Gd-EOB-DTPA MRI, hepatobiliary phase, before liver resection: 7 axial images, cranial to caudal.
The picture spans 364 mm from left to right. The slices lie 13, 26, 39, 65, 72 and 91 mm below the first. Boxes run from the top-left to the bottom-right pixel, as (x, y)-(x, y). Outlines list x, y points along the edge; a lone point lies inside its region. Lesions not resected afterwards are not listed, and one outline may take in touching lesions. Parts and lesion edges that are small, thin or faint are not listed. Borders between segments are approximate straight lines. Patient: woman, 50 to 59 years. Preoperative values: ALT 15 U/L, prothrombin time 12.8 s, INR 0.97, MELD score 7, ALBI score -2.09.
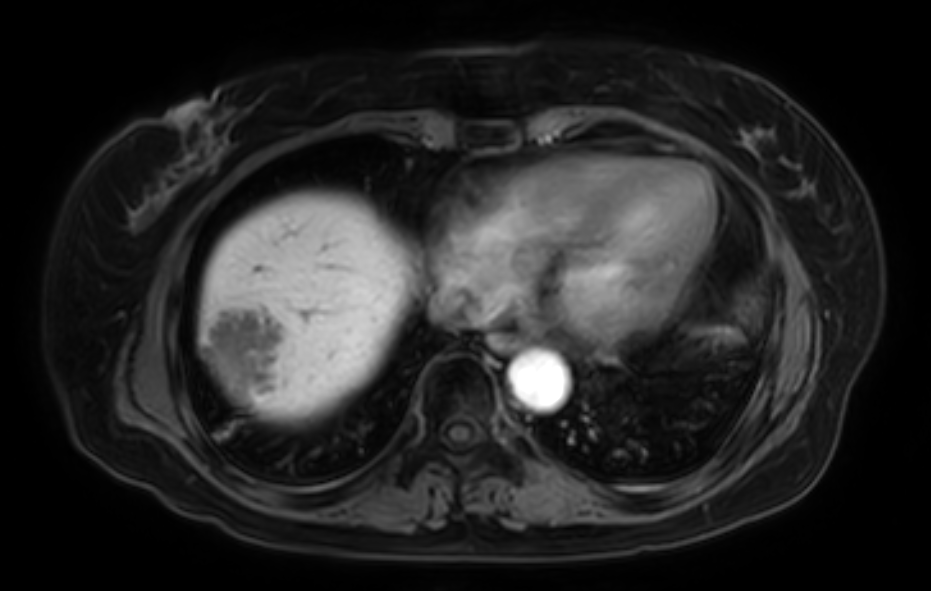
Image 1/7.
Cuts segments II, IV, VII and VIII. Focal liver lesion 1 at (201, 309)-(282, 407), located in segment VIII, partly also segment VII, measuring 40 mm on this slice, hypointense relative to the liver.
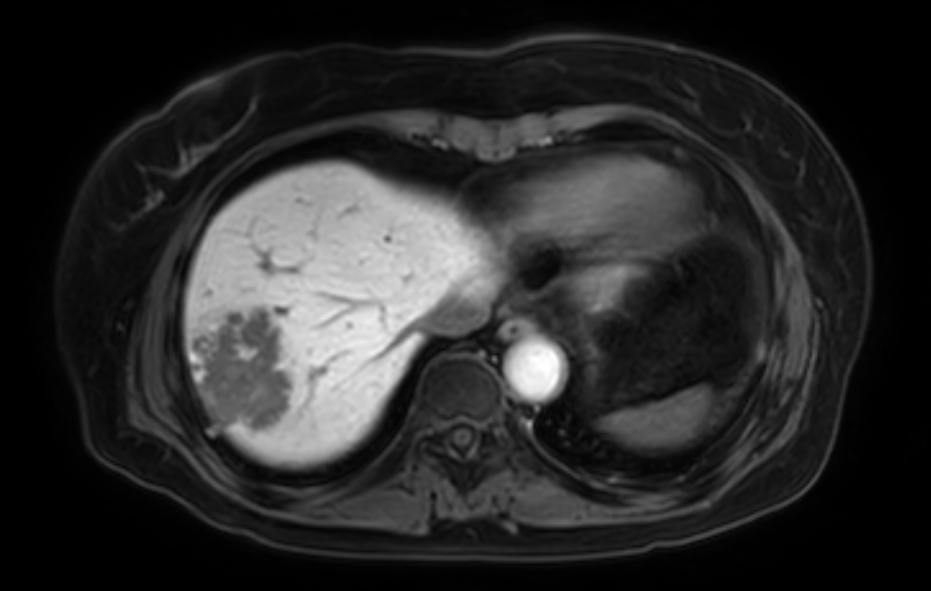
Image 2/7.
Cuts segments II, IV, VII and VIII. Focal liver lesion 1 at (191, 305)-(294, 436), in segments VII and VIII, longest diameter 52 mm here, hypointense to the surrounding liver.
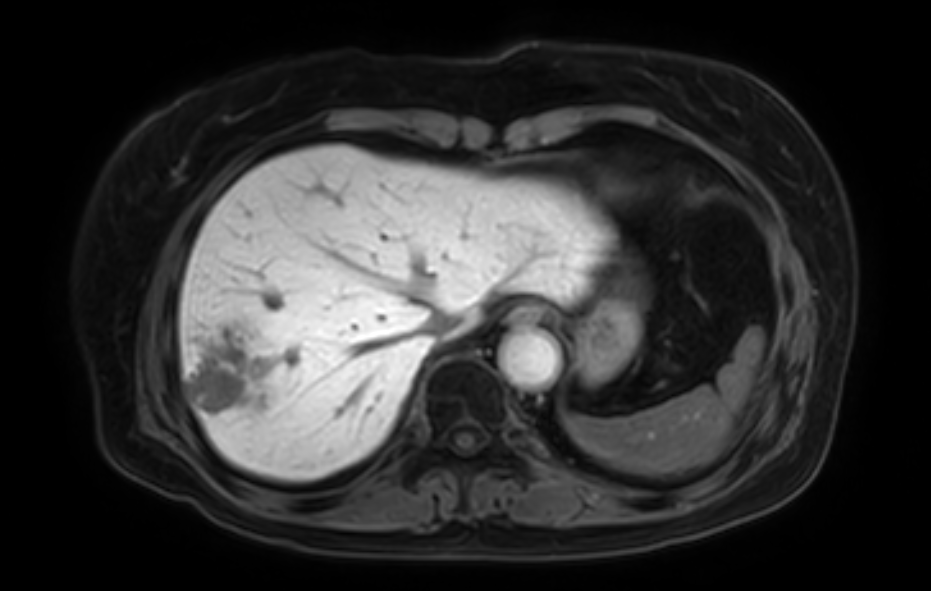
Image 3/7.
Cuts segments I, II, IV, VII and VIII. Focal liver lesion 1 at (185, 321)-(277, 413), in segments VII and VIII, 41 mm across on this slice.
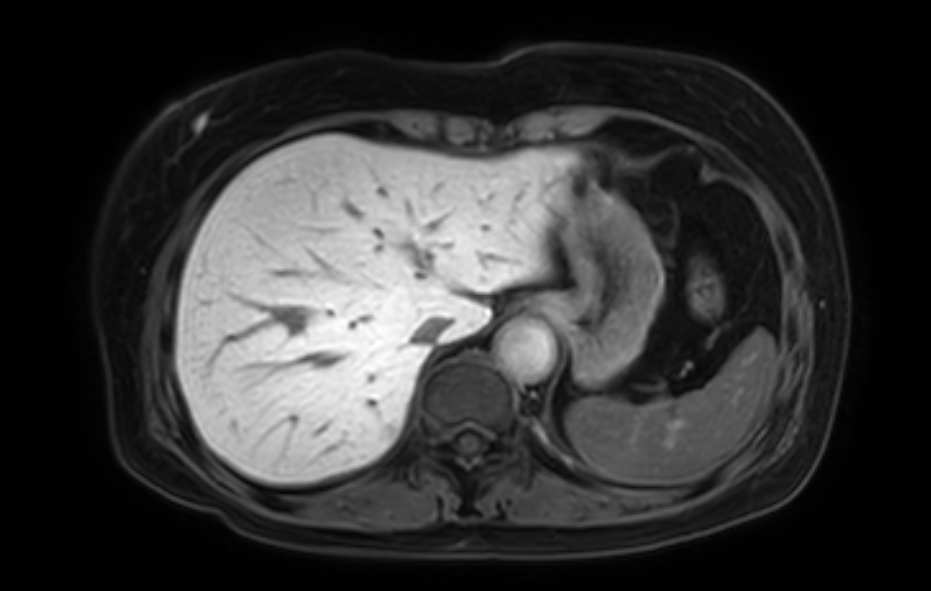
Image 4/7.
Cuts segments I, II, IV, VII and VIII.
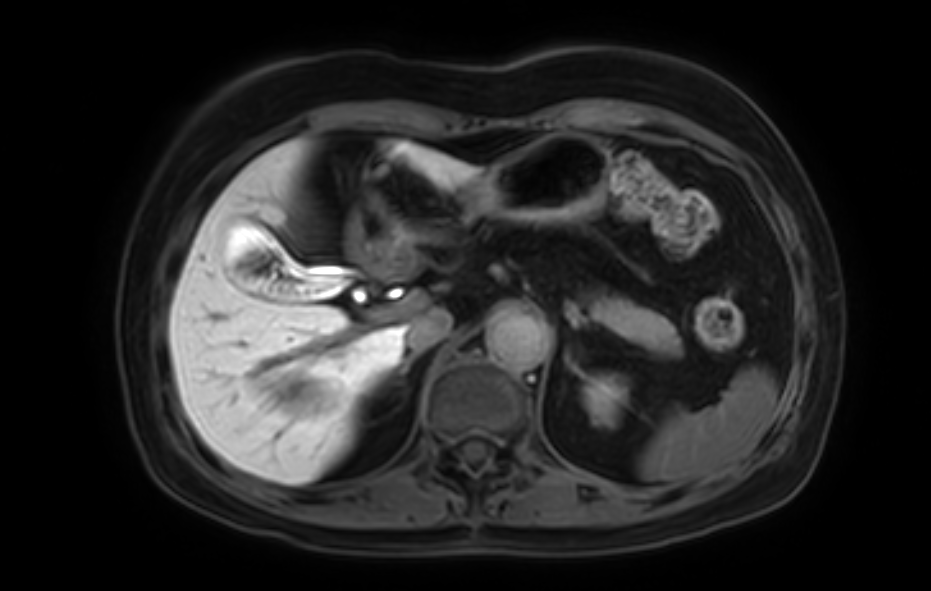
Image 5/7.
Cuts segments III, IV, V and VI. Focal liver lesion 2 at (243, 369)-(344, 422), lying in segment VI, longest diameter 41 mm here.
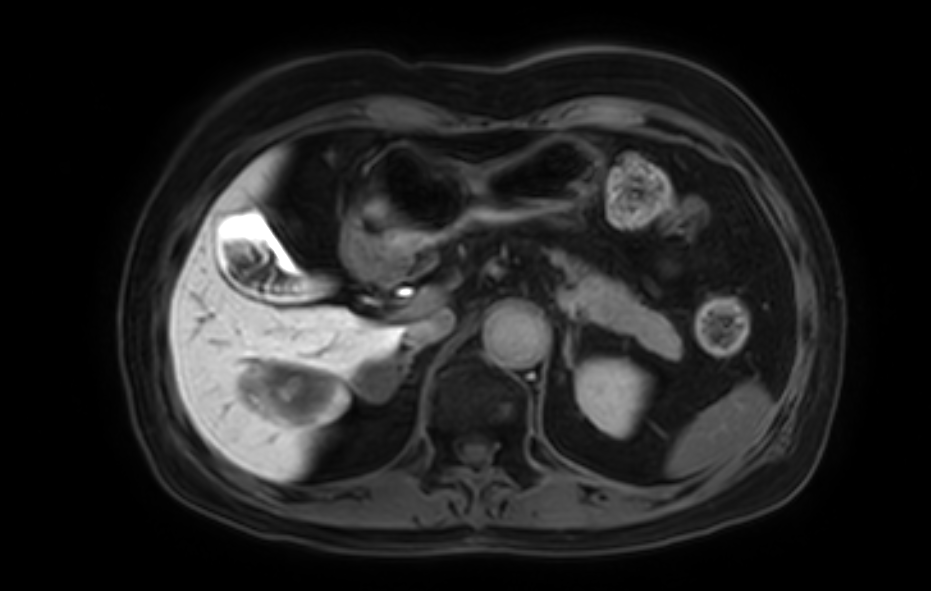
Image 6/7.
Cuts segments IV, V and VI. Focal liver lesion 2 at (237, 355)-(350, 427), lying in segment VI, 46 mm across on this slice, hypointense to the surrounding liver.
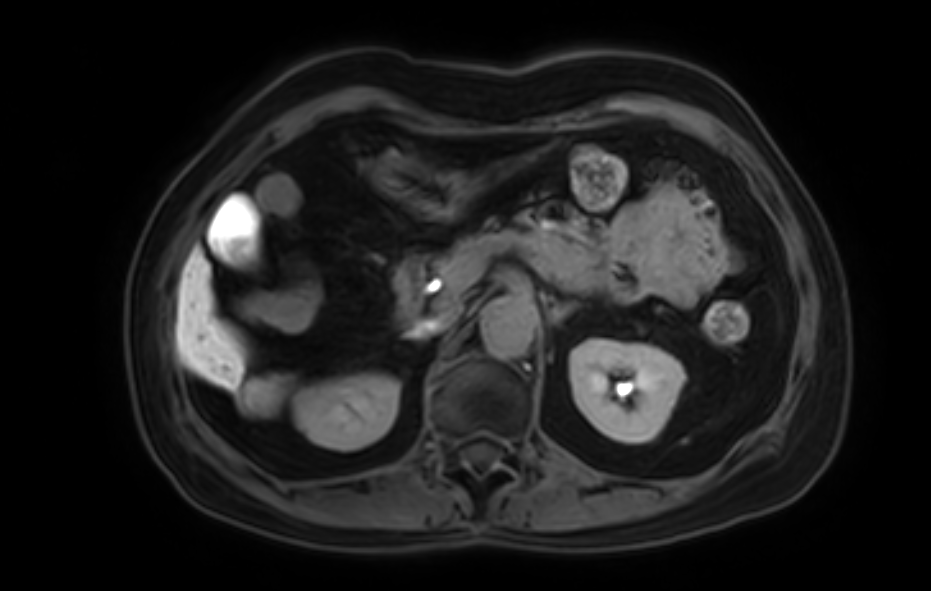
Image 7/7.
Cuts the liver. Focal liver lesion 2 at (247, 374)-(289, 415), measuring 19 mm on this slice, hypointense relative to the liver.
Summary: focal liver lesion 1 in segments VII and VIII, up to 52 mm across; focal liver lesion 2, up to 47 mm across; later resected. Pathology result on record: hepatic metastasis.
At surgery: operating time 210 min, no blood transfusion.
No post-hepatectomy liver failure of grade B or C was recorded.